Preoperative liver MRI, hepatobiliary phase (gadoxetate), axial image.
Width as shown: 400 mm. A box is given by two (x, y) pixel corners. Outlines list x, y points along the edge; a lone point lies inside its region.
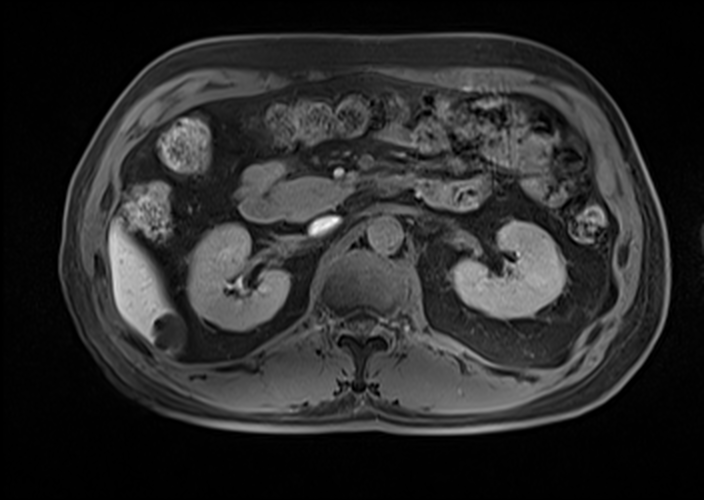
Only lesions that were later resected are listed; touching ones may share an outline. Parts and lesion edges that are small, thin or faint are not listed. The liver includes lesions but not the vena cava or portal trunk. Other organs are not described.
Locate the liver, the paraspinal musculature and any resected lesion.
The liver is seen at outline (110, 222) (119, 222) (143, 255) (153, 260) (153, 269) (171, 307) (183, 316) (185, 343) (177, 351) (166, 351) (150, 343) (120, 315) (114, 303) (108, 255). The right paraspinal musculature occupies (200, 344)-(353, 407). The left paraspinal musculature occupies (368, 348)-(529, 411).
This slice passes through no resected lesion.